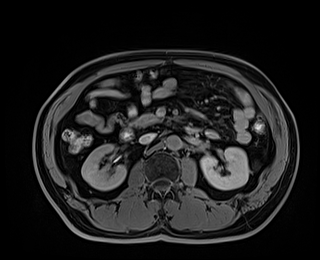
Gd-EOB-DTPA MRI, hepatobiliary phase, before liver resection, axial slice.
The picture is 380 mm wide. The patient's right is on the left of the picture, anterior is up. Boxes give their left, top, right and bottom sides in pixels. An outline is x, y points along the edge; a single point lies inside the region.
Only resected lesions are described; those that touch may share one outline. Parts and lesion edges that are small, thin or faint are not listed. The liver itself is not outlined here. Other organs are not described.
{"right paraspinal musculature": "left=93, top=196, right=158, bottom=229", "left paraspinal musculature": "left=166, top=195, right=232, bottom=229"}